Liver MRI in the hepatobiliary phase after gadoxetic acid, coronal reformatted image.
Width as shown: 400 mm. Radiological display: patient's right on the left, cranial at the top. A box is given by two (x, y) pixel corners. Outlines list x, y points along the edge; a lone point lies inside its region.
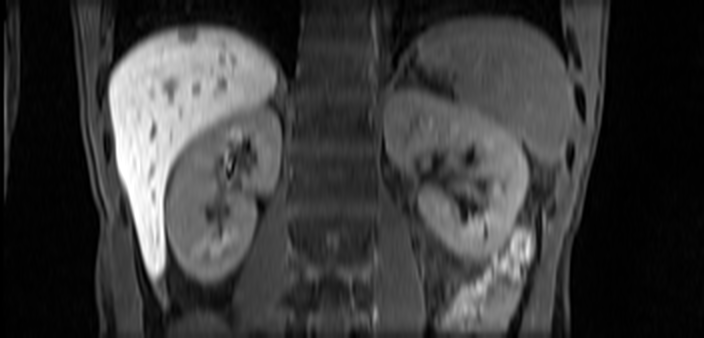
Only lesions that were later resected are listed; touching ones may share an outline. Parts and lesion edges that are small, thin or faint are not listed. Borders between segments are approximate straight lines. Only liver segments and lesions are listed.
On this slice:
- Segment VI (right posterior section, inferior): outline (110, 111) (237, 111) (227, 120) (211, 120) (202, 131) (195, 131) (193, 141) (185, 143) (171, 165) (163, 196) (165, 262) (160, 279) (149, 279) (146, 273) (132, 207) (120, 183)
- Segment VII (right posterior section, superior): outline (171, 26) (228, 26) (231, 32) (246, 37) (269, 59) (275, 70) (273, 93) (267, 94) (260, 105) (249, 105) (246, 110) (109, 110) (108, 85) (114, 64) (137, 42) (146, 42) (153, 32) (168, 32)